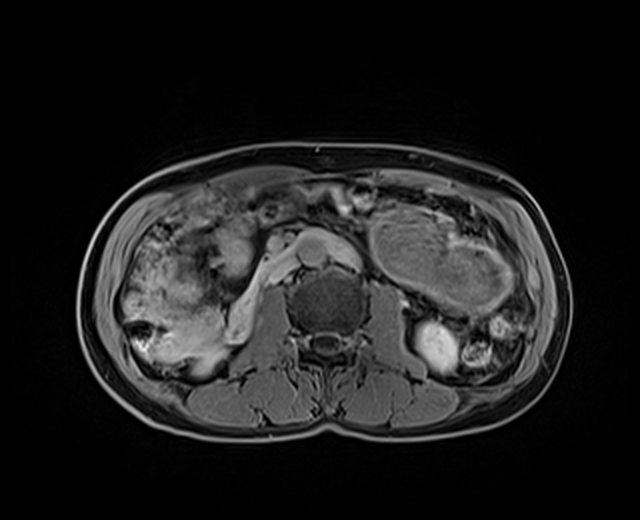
Hepatobiliary-phase MRI of the liver with Gd-EOB-DTPA, axial image.
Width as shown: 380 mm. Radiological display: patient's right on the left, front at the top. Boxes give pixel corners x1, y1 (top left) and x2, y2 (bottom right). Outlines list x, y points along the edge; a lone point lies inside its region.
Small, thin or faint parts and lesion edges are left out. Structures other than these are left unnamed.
The right paraspinal muscle group occupies outline 268,370 285,370 296,376 309,374 319,380 321,399 311,410 309,419 274,423 262,415 255,425 224,425 196,415 188,405 190,394 198,388 216,382 243,386 248,378. The left paraspinal muscle group occupies outline 368,372 399,372 412,386 439,384 453,392 457,405 443,419 423,425 396,427 393,421 381,425 354,423 344,417 344,410 334,397 334,380 338,376 349,376 361,386.